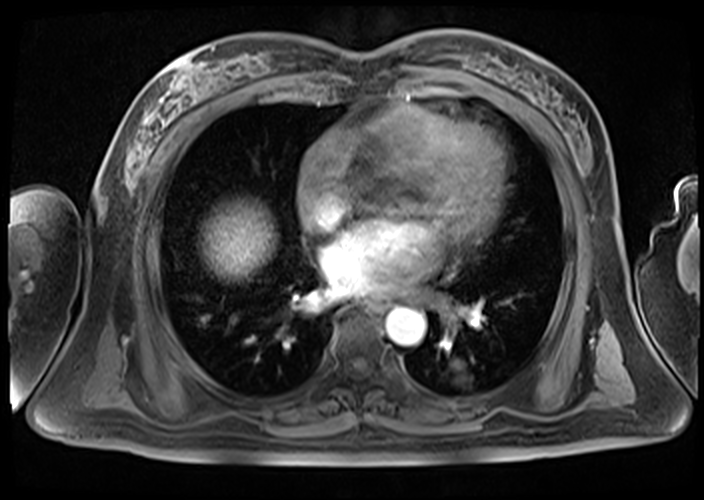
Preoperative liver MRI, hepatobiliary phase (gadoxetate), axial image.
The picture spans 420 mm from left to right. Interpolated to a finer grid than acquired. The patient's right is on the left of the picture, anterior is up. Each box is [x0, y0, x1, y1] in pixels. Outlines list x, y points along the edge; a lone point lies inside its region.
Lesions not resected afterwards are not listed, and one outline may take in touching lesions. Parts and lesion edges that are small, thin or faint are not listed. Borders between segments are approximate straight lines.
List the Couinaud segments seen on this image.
Segment 8.
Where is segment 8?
(242, 238).
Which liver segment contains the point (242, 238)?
Segment 8.